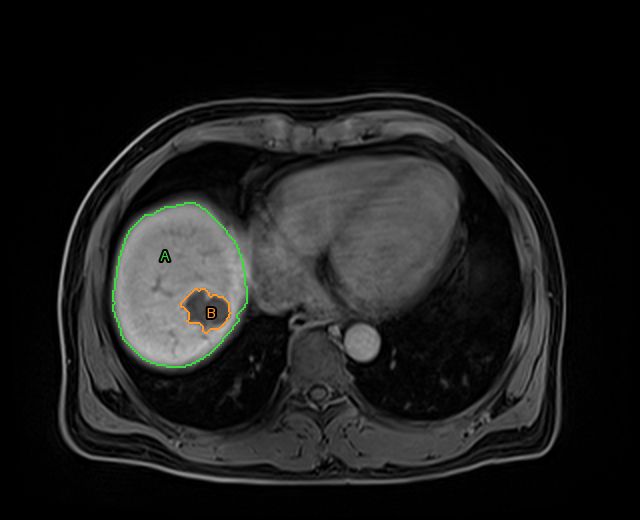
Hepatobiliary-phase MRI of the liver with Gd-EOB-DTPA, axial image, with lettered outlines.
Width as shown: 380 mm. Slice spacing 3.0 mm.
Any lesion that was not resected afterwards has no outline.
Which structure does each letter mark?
A: liver
B: lesion (later resected)